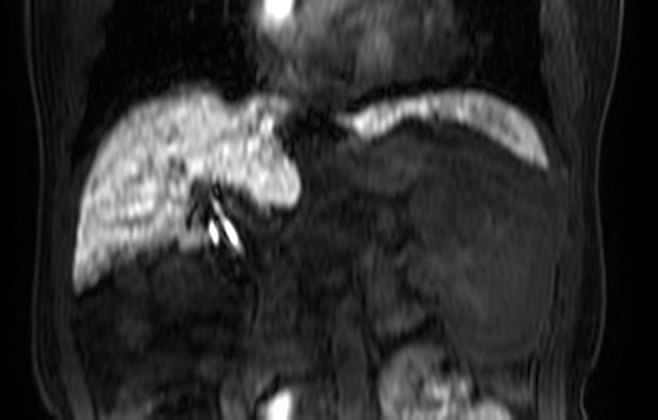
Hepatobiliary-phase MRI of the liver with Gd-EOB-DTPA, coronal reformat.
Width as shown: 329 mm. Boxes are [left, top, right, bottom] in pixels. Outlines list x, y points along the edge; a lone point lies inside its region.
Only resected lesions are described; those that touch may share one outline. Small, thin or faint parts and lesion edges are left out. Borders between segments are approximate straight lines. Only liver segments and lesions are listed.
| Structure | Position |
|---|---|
| segment I | (271, 177) |
| segment II | (501, 121) |
| segment IV | (260, 112) |
| segment V | (115, 219) |
| segment VIII | (194, 135) |